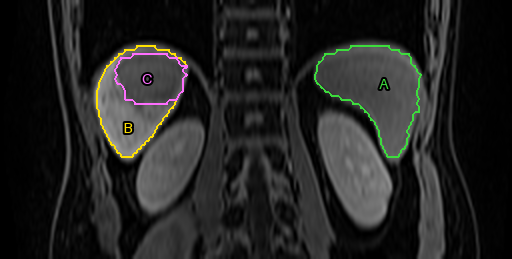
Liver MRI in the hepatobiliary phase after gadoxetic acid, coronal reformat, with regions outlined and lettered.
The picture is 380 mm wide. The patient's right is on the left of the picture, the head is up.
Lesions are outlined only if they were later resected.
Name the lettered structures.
A: spleen
B: liver
C: liver lesion (later resected)